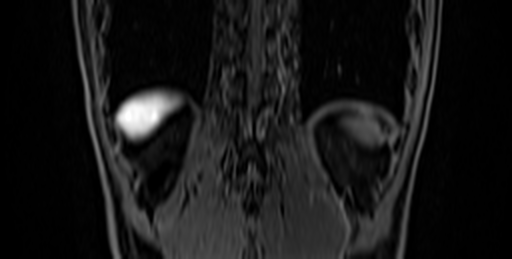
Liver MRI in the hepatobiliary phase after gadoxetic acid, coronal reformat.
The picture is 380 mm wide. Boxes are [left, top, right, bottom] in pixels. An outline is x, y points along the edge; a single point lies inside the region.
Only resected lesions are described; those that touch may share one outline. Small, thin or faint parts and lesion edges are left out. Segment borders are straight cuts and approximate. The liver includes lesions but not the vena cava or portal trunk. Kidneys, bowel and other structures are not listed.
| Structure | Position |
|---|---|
| liver | outline 141,93 166,93 175,104 165,104 163,108 178,109 179,112 159,116 153,124 147,126 149,132 144,133 140,141 131,141 122,132 126,126 120,124 118,114 123,113 130,102 136,101 |
| spleen | outline 351,117 370,117 379,130 379,140 374,145 369,145 361,137 353,137 346,124 |